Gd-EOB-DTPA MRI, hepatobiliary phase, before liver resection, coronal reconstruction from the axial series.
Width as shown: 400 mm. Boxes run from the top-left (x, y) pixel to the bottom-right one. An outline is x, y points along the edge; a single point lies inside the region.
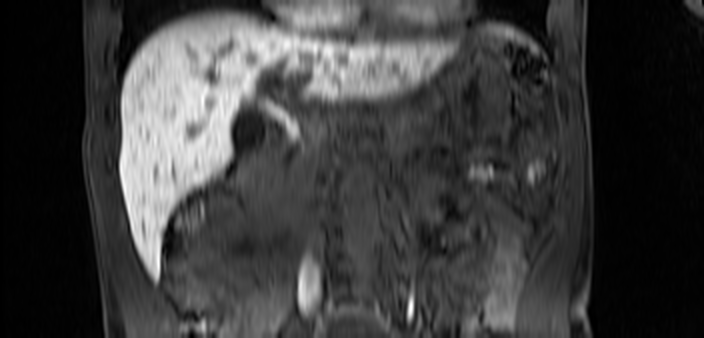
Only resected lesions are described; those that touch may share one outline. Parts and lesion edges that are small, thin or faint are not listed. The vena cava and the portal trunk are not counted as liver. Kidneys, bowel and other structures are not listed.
Liver: outline 190,11 245,11 258,26 311,42 434,37 452,42 453,51 421,83 376,99 366,94 313,99 300,93 312,83 310,73 263,73 257,93 233,112 231,157 225,167 181,194 171,207 159,244 159,278 151,279 134,246 120,178 122,91 142,43.
No resected lesion lies on this slice.